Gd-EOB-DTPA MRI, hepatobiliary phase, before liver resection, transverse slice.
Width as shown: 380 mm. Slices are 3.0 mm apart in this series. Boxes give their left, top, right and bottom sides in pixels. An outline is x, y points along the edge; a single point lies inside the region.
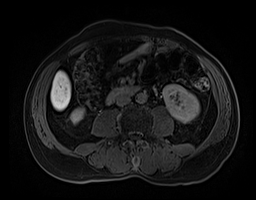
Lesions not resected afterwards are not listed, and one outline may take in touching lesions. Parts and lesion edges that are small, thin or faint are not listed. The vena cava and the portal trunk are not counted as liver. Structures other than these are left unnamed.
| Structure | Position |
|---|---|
| liver | outline (59, 71) (65, 74) (69, 83) (68, 102) (61, 109) (58, 109) (53, 105) (51, 98) (53, 81) (56, 74) |
| right back muscle group (paraspinal) | outline (113, 146) (121, 148) (127, 154) (126, 161) (130, 163) (130, 167) (127, 170) (121, 172) (111, 172) (105, 165) (102, 167) (96, 167) (92, 166) (89, 163) (88, 157) (91, 153) (102, 148) (107, 150) |
| left back muscle group (paraspinal) | outline (143, 147) (151, 149) (152, 154) (156, 148) (164, 147) (171, 152) (175, 153) (180, 159) (176, 166) (166, 173) (162, 173) (161, 166) (155, 172) (146, 173) (141, 168) (143, 159) (140, 156) (140, 152) (144, 148) |